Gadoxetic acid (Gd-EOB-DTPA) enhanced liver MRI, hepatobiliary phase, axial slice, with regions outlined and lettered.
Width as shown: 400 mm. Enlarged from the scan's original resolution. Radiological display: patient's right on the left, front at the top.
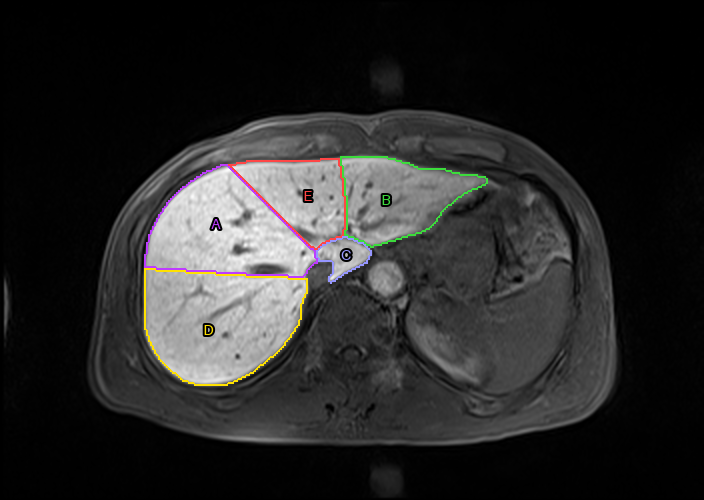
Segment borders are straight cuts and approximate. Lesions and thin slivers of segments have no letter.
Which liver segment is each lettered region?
A: S8
B: S2
C: S1
D: S7
E: S4